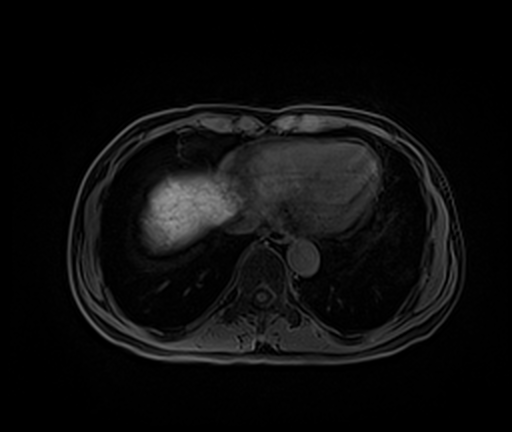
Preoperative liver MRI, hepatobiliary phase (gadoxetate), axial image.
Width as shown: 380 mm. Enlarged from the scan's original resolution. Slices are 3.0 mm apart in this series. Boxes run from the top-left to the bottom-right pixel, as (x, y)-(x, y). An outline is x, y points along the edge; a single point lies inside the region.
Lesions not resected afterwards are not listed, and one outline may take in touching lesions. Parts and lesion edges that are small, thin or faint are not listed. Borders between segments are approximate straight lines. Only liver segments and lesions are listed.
Segment IV (left medial section): outline (178, 178) (205, 178) (219, 184) (229, 202) (229, 211) (222, 217) (177, 191) (164, 187) (166, 182). Segment VIII (right anterior section, superior) lies at outline (162, 186) (221, 216) (221, 219) (217, 223) (204, 225) (183, 241) (163, 245) (152, 243) (146, 235) (144, 218) (150, 209) (152, 194).
No resected lesion lies on this slice.